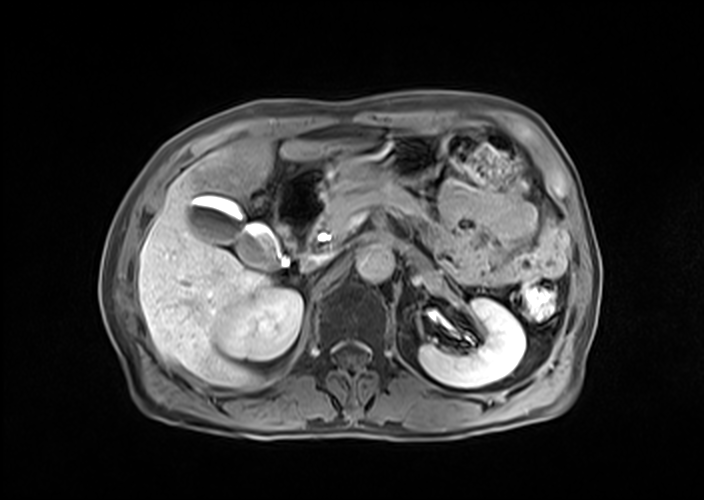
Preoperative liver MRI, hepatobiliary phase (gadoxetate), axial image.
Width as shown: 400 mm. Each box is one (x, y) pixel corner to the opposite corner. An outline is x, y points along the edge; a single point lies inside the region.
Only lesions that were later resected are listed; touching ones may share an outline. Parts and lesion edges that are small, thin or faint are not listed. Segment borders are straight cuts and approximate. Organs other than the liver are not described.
Segment III: outline 294,140 325,142 326,144 333,144 333,149 315,159 290,159 282,155 282,146 286,142 293,142. Segment IV lies at outline 246,144 267,146 271,154 265,181 249,194 247,203 217,191 204,191 191,197 172,191 176,178 198,160. Segment V: outline 170,188 178,196 187,198 185,219 189,231 204,244 229,252 248,272 257,274 259,281 245,297 146,321 140,299 140,256. Segment VI: outline 240,298 219,316 211,334 211,345 226,362 251,374 251,383 212,383 190,371 181,361 164,355 154,343 148,322.
No lesion that was later resected is cut by this slice.